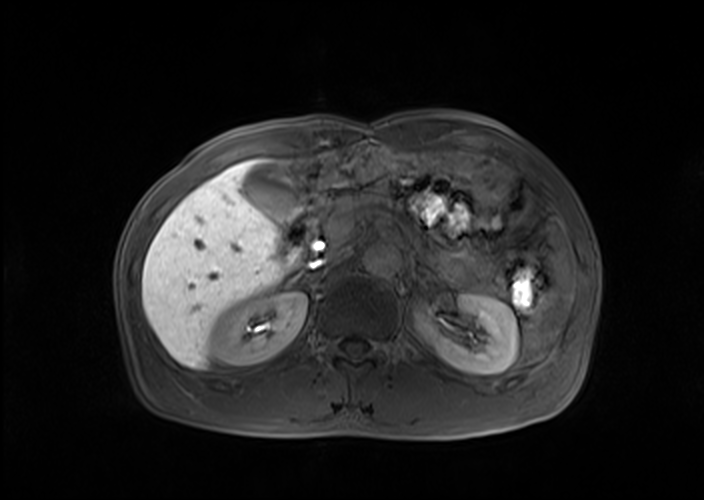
Preoperative liver MRI, hepatobiliary phase (gadoxetate), axial slice.
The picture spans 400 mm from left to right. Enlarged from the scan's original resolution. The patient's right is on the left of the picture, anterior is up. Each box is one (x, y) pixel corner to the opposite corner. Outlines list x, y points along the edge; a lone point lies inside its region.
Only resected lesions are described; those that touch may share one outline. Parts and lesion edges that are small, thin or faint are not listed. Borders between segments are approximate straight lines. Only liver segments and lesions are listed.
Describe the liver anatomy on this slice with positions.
Couinaud segment IV lies at outline 252,158 275,158 275,161 266,161 265,163 258,163 257,165 254,165 249,171 245,172 245,175 240,183 236,179 236,176 230,171 230,166 236,162 243,162 244,160 251,160. Couinaud segment V occupies outline 226,168 239,182 241,197 281,228 279,257 285,266 285,277 279,285 164,227 164,220 188,194. Couinaud segment VI is seen at outline 162,226 275,284 273,289 226,307 217,316 207,334 209,369 180,365 158,341 144,315 142,266 148,248.
This slice passes through no resected lesion.